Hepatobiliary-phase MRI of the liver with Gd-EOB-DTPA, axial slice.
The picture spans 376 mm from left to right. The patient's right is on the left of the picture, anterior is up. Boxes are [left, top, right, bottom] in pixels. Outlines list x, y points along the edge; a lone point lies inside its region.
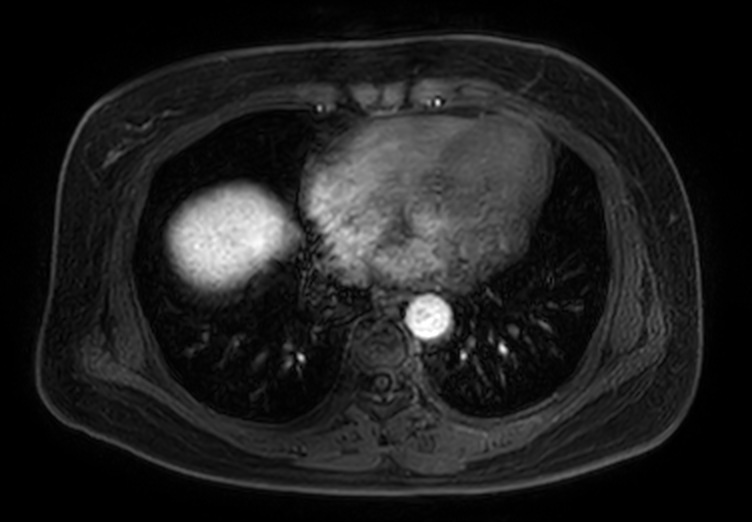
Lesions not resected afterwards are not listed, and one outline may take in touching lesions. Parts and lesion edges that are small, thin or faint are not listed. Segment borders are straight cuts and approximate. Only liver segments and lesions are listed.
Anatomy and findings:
- Segment VIII (right anterior section, superior): outline 226,188 253,190 279,216 285,234 283,241 259,267 245,275 194,279 174,257 172,226 188,204
This slice passes through no resected lesion.